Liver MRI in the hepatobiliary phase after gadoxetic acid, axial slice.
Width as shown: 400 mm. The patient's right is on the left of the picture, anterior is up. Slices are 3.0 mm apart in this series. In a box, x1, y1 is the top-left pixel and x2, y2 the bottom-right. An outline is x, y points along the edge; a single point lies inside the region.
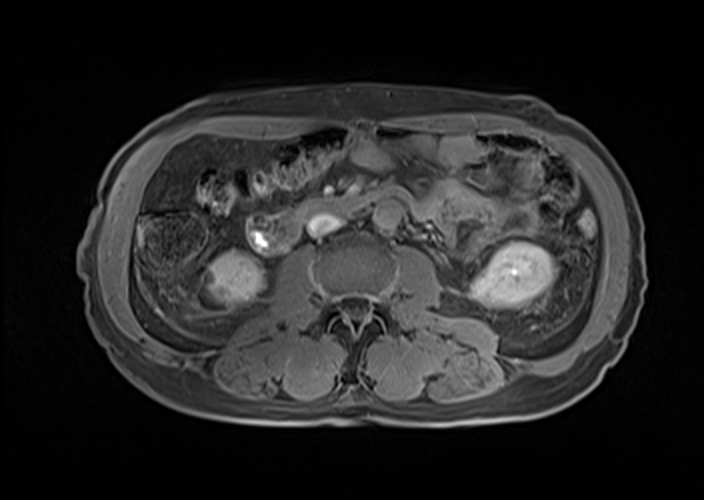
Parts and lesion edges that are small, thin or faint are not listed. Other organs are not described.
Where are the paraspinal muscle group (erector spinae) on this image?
The right paraspinal muscle group (erector spinae) is seen at outline 278,338 295,338 298,342 327,340 341,346 341,377 335,387 315,397 300,399 286,391 283,381 276,381 261,395 248,397 232,389 220,377 216,368 222,360 267,348. The left paraspinal muscle group (erector spinae) occupies outline 416,336 427,336 499,366 499,385 485,395 455,401 436,401 427,389 420,389 403,399 380,395 378,386 370,379 368,352 380,342 411,344.